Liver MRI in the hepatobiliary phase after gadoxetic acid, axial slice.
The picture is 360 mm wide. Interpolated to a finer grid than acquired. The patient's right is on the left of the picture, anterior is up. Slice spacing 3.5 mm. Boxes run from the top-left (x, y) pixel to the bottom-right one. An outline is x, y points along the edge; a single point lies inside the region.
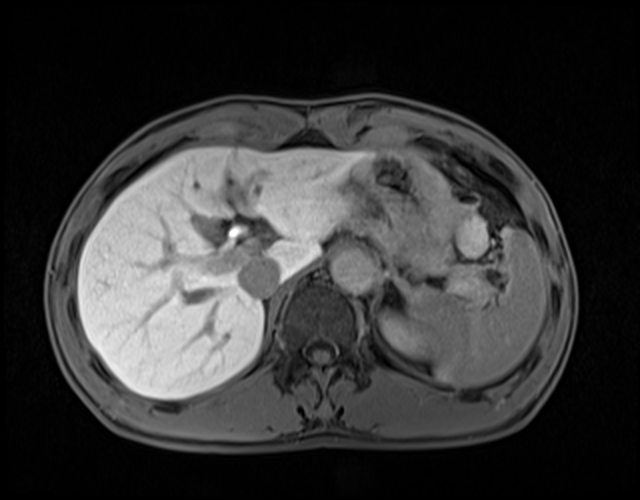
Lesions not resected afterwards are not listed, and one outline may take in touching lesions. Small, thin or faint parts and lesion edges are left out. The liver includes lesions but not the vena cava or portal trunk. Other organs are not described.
The liver occupies (74, 148) to (375, 397). The spleen is seen at outline 508,228 525,232 541,254 543,305 537,329 523,353 493,377 444,383 436,375 444,334 431,321 412,317 408,300 418,290 433,290 474,316 497,308 506,295.
No resected lesion lies on this slice.